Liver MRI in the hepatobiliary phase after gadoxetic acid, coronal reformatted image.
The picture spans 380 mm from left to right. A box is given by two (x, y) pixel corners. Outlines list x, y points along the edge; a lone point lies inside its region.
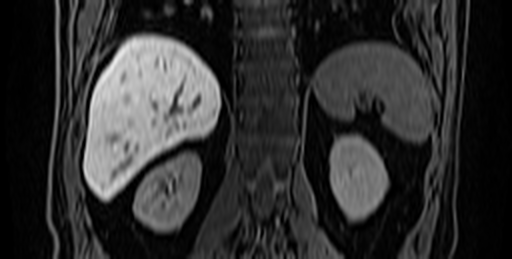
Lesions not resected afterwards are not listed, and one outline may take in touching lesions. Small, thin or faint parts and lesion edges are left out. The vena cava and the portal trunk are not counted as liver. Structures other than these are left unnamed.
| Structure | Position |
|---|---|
| liver | outline (139, 32) (164, 32) (187, 45) (191, 53) (197, 53) (221, 86) (219, 112) (204, 137) (198, 141) (174, 141) (164, 153) (145, 161) (143, 168) (113, 195) (111, 201) (102, 201) (92, 193) (82, 168) (90, 102) (96, 82) (110, 63) (116, 45) |
| spleen | outline (359, 40) (384, 40) (417, 65) (431, 94) (433, 122) (422, 141) (398, 136) (386, 120) (386, 102) (374, 92) (351, 94) (351, 116) (332, 116) (322, 108) (312, 91) (320, 61) |
No resected lesion lies on this slice.